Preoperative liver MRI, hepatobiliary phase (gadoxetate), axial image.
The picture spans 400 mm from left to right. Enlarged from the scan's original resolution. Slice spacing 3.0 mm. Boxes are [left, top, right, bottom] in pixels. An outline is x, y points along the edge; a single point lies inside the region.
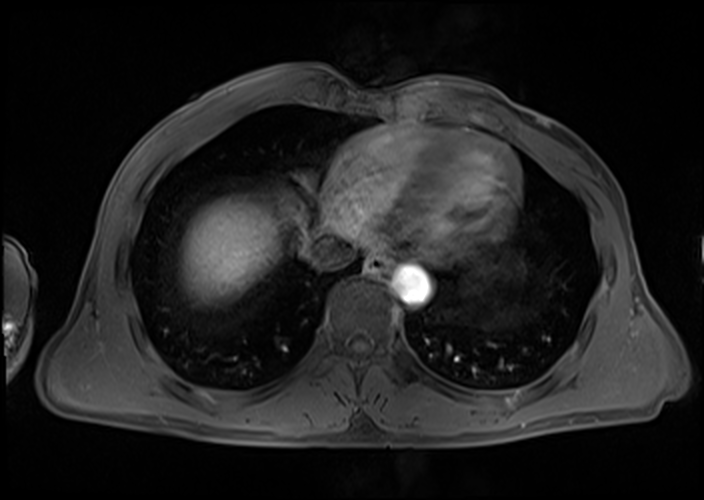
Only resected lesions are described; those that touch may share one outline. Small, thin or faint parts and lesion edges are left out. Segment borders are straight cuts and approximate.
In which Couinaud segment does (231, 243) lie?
Segment VIII (right anterior section, superior).
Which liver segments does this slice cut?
Segment VIII.